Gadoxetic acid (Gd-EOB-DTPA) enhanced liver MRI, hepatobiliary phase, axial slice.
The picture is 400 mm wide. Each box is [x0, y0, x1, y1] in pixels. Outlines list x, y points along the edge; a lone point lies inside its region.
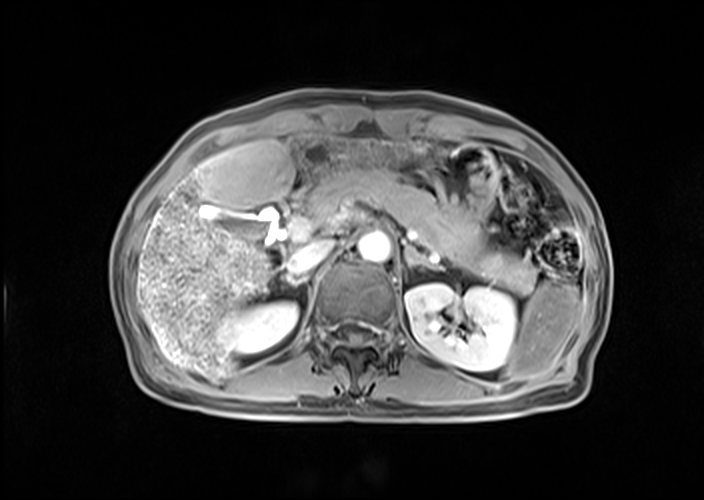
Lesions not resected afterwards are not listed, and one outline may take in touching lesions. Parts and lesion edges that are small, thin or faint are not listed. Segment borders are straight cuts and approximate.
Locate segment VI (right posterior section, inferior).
Outline 176,286 265,286 263,291 220,311 211,322 211,335 219,356 219,379 208,379 187,365 172,363 162,353 146,323 138,288.
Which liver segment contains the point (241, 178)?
Segment IV (left medial section).
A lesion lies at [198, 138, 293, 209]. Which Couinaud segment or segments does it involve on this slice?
Segment IV.
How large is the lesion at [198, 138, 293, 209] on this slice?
About 57 mm.
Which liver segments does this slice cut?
Segments III, IV, V and VI.
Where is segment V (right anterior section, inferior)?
Outline 170,194 199,210 204,220 219,222 247,240 263,283 138,287 138,258 142,244 154,216.
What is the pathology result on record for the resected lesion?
Hepatocellular carcinoma.